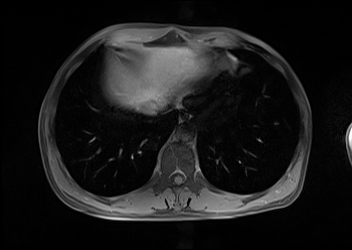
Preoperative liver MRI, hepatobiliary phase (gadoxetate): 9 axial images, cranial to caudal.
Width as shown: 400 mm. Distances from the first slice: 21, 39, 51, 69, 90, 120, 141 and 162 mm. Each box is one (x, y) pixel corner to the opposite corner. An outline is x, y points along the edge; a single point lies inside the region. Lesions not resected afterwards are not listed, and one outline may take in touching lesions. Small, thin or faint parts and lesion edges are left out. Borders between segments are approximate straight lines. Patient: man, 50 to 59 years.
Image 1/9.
Shows Couinaud segments II, IV and VIII.
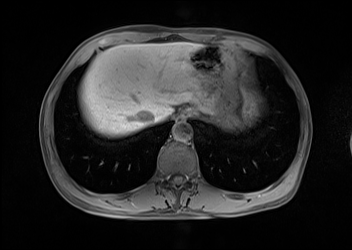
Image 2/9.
Shows Couinaud segments I, II, IV, VII and VIII.
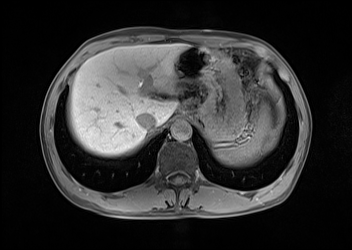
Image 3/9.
Shows Couinaud segments I, II, IV, VII and VIII.
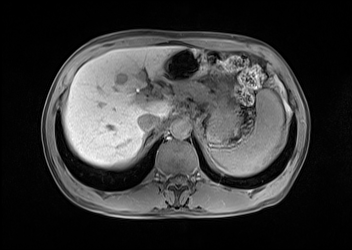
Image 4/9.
Shows Couinaud segments I, III, IV, VII and VIII. Hepatic lesion at (114, 73) to (128, 85), lying in Couinaud segment IV, 18 mm across on this slice, hypointense to the surrounding liver.
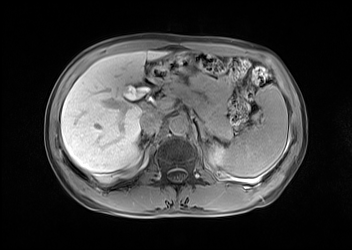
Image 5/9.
Shows Couinaud segments III, IV, V and VI.
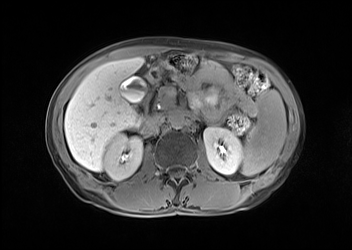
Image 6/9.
Shows Couinaud segments IV, V and VI.
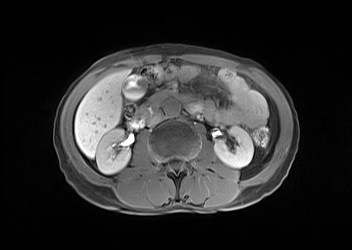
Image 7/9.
Shows Couinaud segments V and VI.
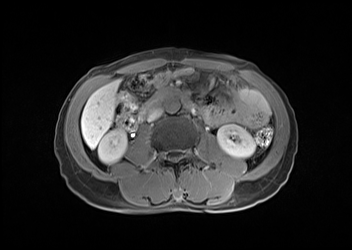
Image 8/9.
Shows the liver.
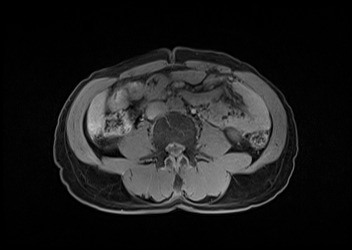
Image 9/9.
Shows the liver.
Overall: hepatic lesion in Couinaud segment IV, up to 18 mm across; later resected. Histology of the resected specimen: hepatocellular carcinoma.